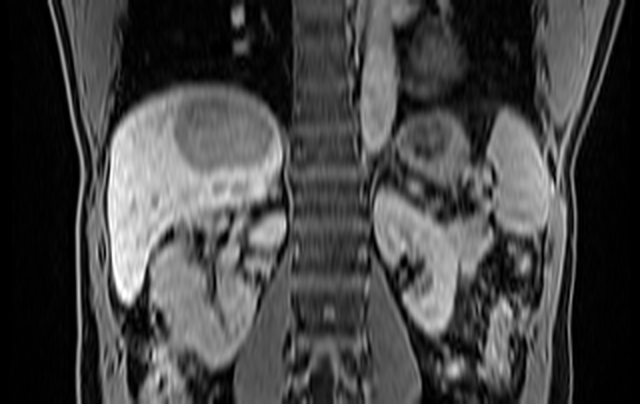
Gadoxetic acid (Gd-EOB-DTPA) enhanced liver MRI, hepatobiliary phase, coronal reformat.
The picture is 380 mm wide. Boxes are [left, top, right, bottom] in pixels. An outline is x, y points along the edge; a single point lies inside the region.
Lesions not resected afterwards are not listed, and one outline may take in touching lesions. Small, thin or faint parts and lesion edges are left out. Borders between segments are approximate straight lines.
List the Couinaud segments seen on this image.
Couinaud segments VI and VII.
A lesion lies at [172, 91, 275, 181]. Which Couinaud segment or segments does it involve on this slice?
Couinaud segment VII.
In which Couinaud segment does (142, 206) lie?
Couinaud segment VI.
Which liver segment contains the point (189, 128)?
Couinaud segment VII.
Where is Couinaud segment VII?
Outline 171,86 228,86 231,91 240,91 243,96 260,101 271,112 279,140 283,142 279,170 110,171 112,132 135,106 140,106 149,96 168,91.
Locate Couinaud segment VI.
Outline 110,172 275,175 269,178 264,196 251,196 242,206 225,206 222,211 195,211 192,221 175,221 151,248 141,291 127,307 118,296 112,271 106,210.